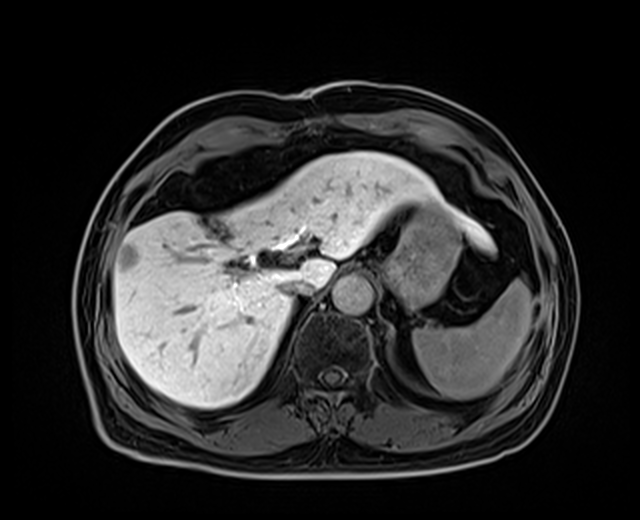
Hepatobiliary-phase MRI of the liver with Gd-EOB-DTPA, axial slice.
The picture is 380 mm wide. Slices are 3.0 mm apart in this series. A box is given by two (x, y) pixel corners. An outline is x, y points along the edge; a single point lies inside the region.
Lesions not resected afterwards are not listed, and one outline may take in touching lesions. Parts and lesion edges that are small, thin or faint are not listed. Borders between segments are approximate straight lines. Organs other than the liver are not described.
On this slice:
- Segment I: outline (314, 256) (325, 256) (333, 260) (335, 264) (335, 269) (325, 285) (314, 287) (305, 281) (280, 281) (278, 277) (280, 272) (295, 270) (302, 265) (304, 260)
- Segment II: outline (348, 152) (377, 152) (399, 158) (425, 174) (437, 195) (425, 201) (408, 201) (400, 205) (363, 245) (341, 259) (330, 259) (322, 255) (320, 240) (314, 235) (298, 172) (322, 156) and outline (458, 216) (465, 216) (468, 220) (471, 220) (478, 226) (481, 226) (485, 230) (485, 233) (491, 238) (493, 249) (484, 249) (483, 247) (480, 247) (462, 227)
- Segment IV: outline (294, 174) (299, 174) (301, 180) (313, 235) (300, 237) (281, 249) (264, 247) (254, 251) (238, 245) (226, 229) (224, 216) (265, 198)
- Segment VII: outline (274, 284) (277, 284) (277, 291) (289, 300) (289, 311) (265, 371) (257, 383) (235, 401) (215, 407) (182, 403) (152, 387) (136, 371) (122, 349) (116, 314) (133, 314)
- Segment VIII: outline (174, 212) (193, 214) (210, 238) (235, 250) (225, 262) (225, 273) (230, 278) (239, 282) (262, 274) (277, 274) (279, 283) (133, 313) (116, 313) (116, 254) (124, 245) (126, 236) (132, 230)
- Liver lesion: outline (124, 244) (133, 244) (141, 252) (141, 257) (133, 269) (127, 273) (120, 273) (116, 269) (116, 254); in segment VIII; 19 mm across on this slice; hypointense to the surrounding liver